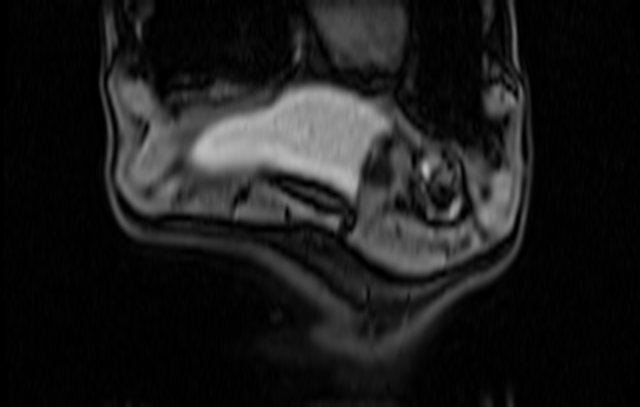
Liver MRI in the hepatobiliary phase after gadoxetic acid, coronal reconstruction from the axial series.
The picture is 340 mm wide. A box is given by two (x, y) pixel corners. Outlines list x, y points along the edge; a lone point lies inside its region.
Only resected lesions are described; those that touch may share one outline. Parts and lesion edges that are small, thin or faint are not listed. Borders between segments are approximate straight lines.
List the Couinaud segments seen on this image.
Segments II, III and IV.
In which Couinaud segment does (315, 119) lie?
Segment II.